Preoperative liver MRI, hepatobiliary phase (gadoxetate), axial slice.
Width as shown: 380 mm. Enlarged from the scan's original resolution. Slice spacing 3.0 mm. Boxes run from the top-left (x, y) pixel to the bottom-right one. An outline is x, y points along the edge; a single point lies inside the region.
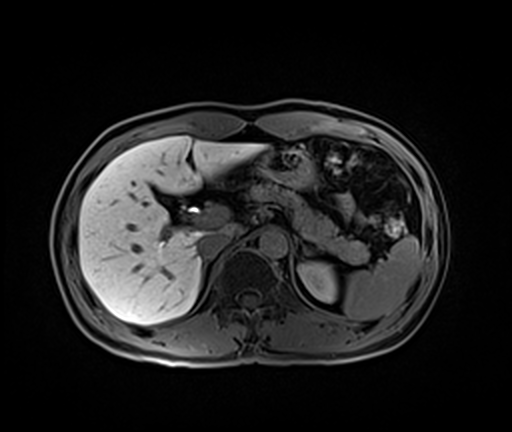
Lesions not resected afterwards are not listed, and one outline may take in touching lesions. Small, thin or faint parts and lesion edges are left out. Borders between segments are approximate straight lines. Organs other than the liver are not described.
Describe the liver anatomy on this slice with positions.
S3 occupies (194, 140) to (269, 175). S4 occupies outline 168,136 187,136 191,140 185,161 201,180 195,189 181,193 162,191 157,185 148,183 120,157 124,152 144,142. S5 occupies outline 118,156 149,184 153,199 165,208 167,221 161,228 159,237 165,242 176,232 195,232 195,249 80,249 80,210 84,196 102,170. S6 is seen at (80, 250) to (199, 323).
No resected lesion lies on this slice.